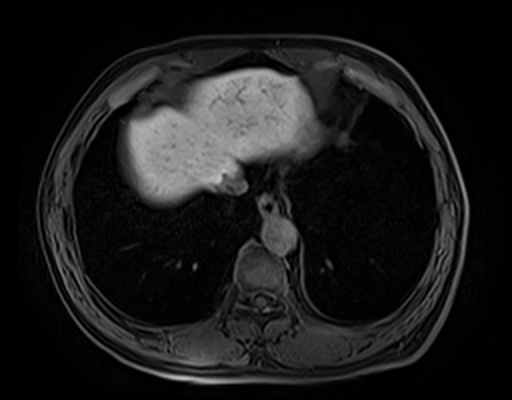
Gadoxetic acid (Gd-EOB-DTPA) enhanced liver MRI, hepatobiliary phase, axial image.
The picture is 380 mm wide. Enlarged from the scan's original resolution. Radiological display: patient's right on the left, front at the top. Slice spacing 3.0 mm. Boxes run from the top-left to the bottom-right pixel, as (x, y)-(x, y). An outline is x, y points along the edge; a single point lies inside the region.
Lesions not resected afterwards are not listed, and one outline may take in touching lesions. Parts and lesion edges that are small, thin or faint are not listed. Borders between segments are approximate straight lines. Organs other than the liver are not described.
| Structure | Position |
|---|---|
| S2 | (261, 113) |
| S4 | (195, 131) |
| S8 | (161, 173) |
No lesion that was later resected is cut by this slice.